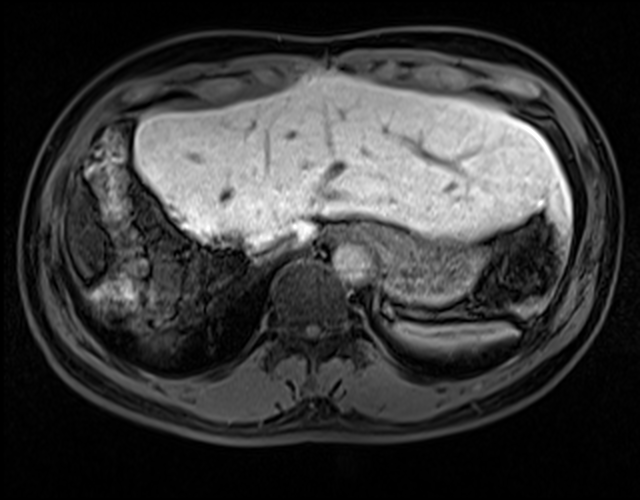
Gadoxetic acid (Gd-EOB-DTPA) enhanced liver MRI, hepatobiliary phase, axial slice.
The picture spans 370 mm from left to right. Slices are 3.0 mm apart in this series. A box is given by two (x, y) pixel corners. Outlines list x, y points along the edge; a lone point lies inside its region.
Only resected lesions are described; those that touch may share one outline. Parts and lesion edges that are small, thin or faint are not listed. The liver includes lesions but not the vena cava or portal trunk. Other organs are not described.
Liver: (134, 72)-(571, 245). The spleen occupies outline (404, 326) (423, 330) (424, 332) (485, 330) (494, 326) (499, 326) (501, 329) (491, 335) (464, 335) (461, 339) (456, 339) (455, 341) (424, 341) (423, 339) (414, 339) (406, 335) (402, 331).
This slice passes through no resected lesion.